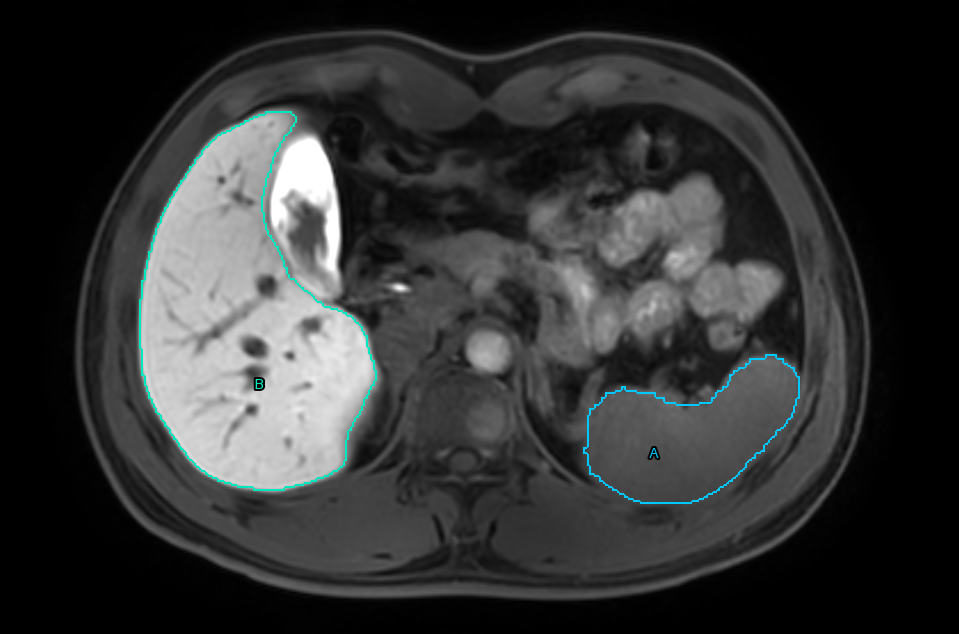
Preoperative liver MRI, hepatobiliary phase (gadoxetate), transverse slice, with lettered outlines.
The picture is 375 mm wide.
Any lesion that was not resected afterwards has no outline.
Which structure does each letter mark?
A: spleen
B: liver